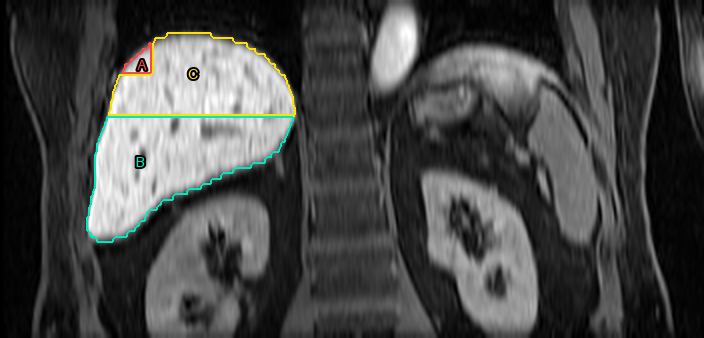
Hepatobiliary-phase MRI of the liver with Gd-EOB-DTPA, coronal reformatted image, with regions outlined and lettered.
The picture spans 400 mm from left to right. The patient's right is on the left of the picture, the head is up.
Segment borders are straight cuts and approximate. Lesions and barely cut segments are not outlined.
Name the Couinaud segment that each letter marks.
A: Couinaud segment VIII
B: Couinaud segment VI
C: Couinaud segment VII